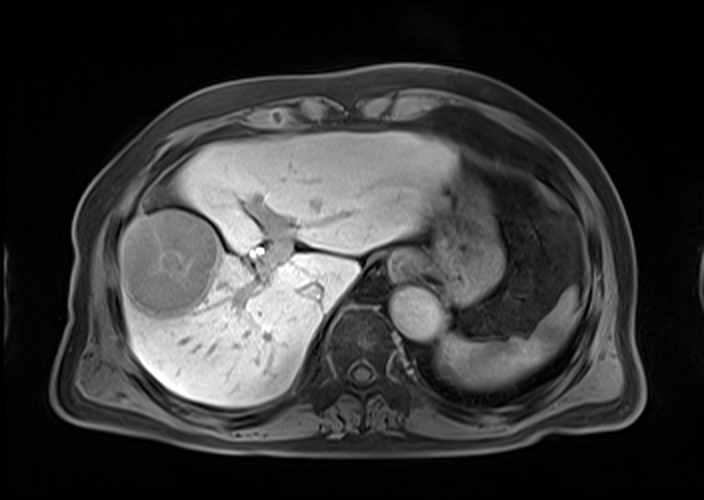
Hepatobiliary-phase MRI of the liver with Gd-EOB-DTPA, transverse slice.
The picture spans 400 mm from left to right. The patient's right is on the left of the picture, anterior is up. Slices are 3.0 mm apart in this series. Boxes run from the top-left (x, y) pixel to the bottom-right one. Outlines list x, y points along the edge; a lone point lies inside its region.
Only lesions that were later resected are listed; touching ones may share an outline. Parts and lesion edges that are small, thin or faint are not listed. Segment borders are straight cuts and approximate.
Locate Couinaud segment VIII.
Outline 158,212 199,218 232,256 236,254 222,236 249,246 235,257 258,282 278,262 287,260 309,301 134,357 118,287 118,242 136,216.
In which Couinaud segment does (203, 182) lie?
Couinaud segment IV.
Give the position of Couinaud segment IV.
Outline 208,144 213,146 251,202 247,213 259,232 251,247 220,235 215,225 176,197 166,185 190,156.
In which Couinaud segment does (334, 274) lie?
Couinaud segment I.
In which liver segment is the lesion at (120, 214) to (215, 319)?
Couinaud segment VIII.
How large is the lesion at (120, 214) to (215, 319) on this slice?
About 63 mm.
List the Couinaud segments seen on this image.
Couinaud segments I, II, IV, VII and VIII.
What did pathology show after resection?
Hepatocellular carcinoma.